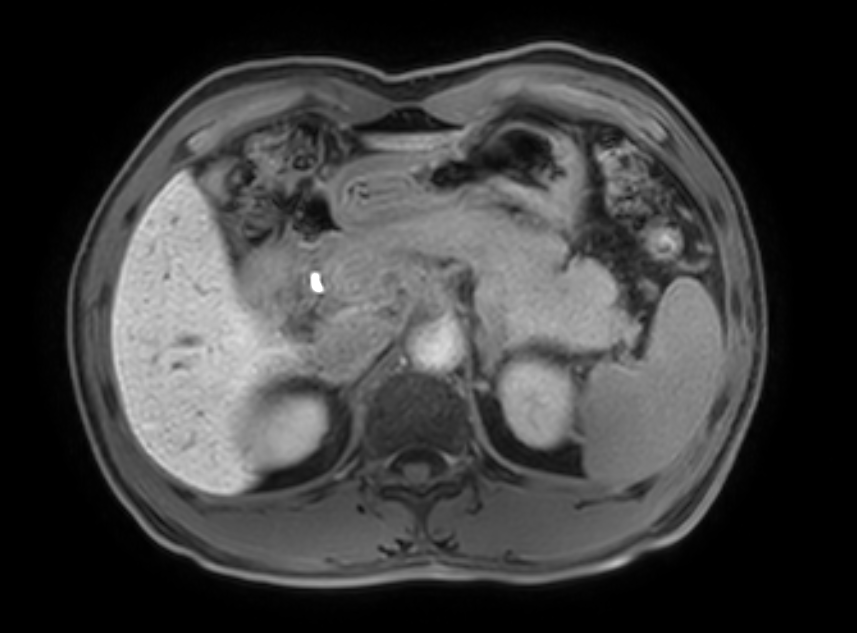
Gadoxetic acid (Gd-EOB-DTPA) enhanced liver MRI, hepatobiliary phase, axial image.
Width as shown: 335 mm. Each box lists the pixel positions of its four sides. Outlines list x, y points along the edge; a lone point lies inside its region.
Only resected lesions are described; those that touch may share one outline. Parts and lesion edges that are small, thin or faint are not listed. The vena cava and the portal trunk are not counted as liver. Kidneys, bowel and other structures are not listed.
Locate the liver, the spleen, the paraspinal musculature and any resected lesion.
The liver lies at box left=109, top=177, right=280, bottom=493 and point (393, 142). The spleen lies at left=586, top=281, right=719, bottom=484. The right paraspinal musculature lies at (336, 528). The left paraspinal musculature is seen at left=428, top=485, right=641, bottom=556.
This slice passes through no resected lesion.